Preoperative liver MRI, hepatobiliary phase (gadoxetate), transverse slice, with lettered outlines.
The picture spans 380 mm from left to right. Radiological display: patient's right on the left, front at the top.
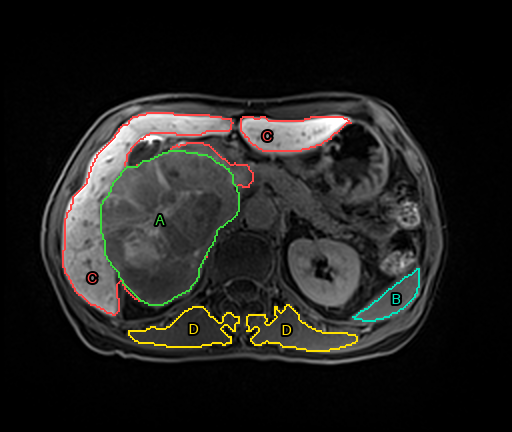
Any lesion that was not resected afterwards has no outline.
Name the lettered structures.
A: hepatic lesion (later resected)
B: spleen
C: liver
D: paraspinal muscle group